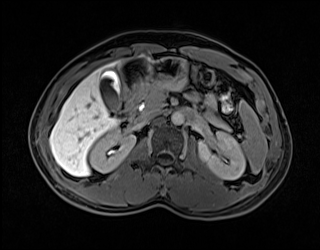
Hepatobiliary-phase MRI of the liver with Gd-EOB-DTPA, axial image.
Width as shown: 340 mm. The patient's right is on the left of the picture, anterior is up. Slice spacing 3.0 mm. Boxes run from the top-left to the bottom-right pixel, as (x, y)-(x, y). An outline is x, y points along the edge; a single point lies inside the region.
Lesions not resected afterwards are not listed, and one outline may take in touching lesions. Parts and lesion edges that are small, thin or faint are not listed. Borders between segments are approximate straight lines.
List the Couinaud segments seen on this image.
S5 and S6.
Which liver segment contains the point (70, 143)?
S6.
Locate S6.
Outline (87, 123) (115, 123) (115, 124) (100, 134) (89, 146) (85, 155) (88, 174) (74, 175) (56, 160) (52, 151) (50, 137) (56, 124).